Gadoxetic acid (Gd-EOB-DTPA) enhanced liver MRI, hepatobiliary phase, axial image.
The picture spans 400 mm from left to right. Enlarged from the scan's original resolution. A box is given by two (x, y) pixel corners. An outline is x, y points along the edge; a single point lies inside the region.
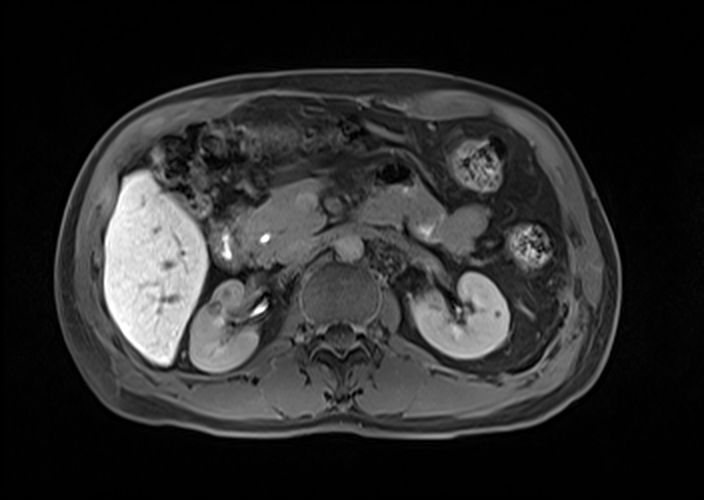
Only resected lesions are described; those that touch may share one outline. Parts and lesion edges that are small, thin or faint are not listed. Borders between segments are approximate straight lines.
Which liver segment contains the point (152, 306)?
Segment 6.
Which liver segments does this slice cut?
Segments 5 and 6.
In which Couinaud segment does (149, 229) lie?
Segment 5.